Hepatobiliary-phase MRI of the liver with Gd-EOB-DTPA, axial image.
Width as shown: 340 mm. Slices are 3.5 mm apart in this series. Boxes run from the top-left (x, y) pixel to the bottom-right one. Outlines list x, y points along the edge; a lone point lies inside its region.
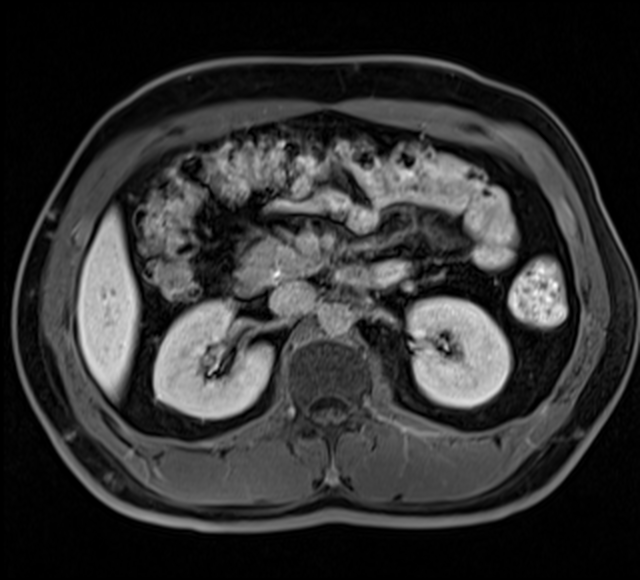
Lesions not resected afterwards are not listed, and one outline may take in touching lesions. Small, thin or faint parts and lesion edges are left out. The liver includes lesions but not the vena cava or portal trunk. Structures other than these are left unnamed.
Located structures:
- Liver: (78, 214) to (135, 393)
- Right paraspinal musculature: (158, 438) to (327, 503)
- Left paraspinal musculature: (342, 432) to (501, 501)
No lesion that was later resected is cut by this slice.